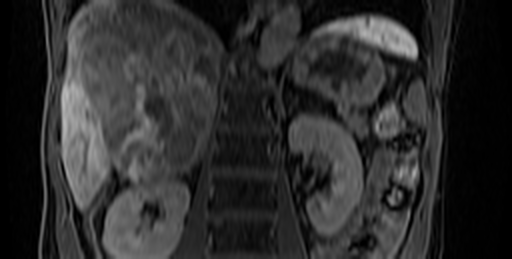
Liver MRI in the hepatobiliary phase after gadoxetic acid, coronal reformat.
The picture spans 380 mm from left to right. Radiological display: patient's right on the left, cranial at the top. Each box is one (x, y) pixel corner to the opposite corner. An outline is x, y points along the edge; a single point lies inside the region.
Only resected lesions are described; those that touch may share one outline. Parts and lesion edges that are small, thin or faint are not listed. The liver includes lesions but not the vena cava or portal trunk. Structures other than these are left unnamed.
The liver is seen at outline 86,0 173,0 179,8 198,16 209,33 209,47 217,53 219,83 215,87 219,99 209,140 201,142 203,148 191,159 190,169 177,173 174,181 131,181 112,166 103,184 93,191 89,205 82,209 66,176 60,98 66,83 70,21 86,6 and outline 345,16 388,16 390,20 396,20 415,37 417,59 409,60 407,56 397,56 395,52 389,52 383,44 365,44 354,35 314,35 315,28 321,28 331,20 343,20. The spleen is seen at outline 415,81 422,81 425,90 425,124 418,124 416,120 412,120 406,108 406,98 410,86. The hepatic lesion is seen at outline 118,0 192,12 217,53 209,140 186,169 162,181 123,177 114,168 104,140 106,110 94,108 80,83 84,9, measuring 142 mm on this slice, hypointense relative to the liver.